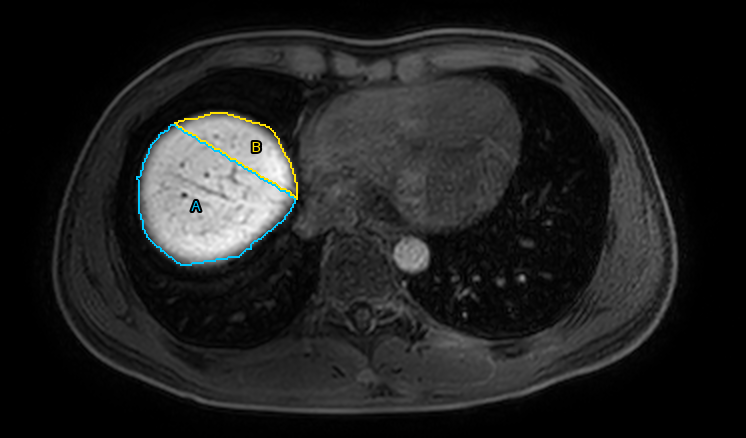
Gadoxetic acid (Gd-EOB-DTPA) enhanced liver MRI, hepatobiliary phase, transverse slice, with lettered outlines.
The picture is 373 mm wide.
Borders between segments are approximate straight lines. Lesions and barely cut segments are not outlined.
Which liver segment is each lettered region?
A: Couinaud segment VIII
B: Couinaud segment IV